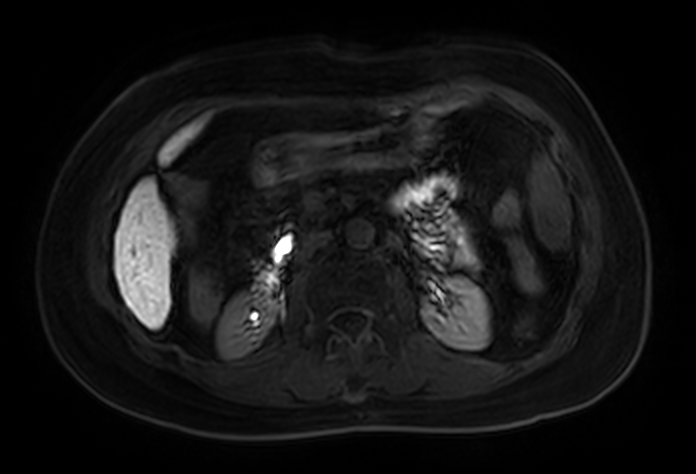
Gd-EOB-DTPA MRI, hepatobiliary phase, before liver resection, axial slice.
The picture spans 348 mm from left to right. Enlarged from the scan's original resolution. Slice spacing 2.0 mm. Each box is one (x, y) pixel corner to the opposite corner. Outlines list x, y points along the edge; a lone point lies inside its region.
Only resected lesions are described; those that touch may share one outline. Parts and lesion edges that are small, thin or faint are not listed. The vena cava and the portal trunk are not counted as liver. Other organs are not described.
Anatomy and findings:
- Liver: outline 146,176 153,178 157,199 173,236 167,258 169,307 157,327 146,325 134,313 122,295 116,275 120,220 130,194 and outline 206,112 211,112 211,115 205,122 205,125 202,125 201,129 195,134 195,137 190,139 185,144 185,147 171,161 167,163 158,163 158,150 164,145 164,142 182,126 193,122 198,116
- Spleen: outline 538,152 541,152 555,168 559,185 565,192 565,199 569,204 571,237 565,247 552,245 540,233 534,217 534,192 530,187 530,174 534,167 534,156
- Right paraspinal muscle group: outline 294,348 321,350 325,359 339,368 339,387 333,395 306,399 286,389 289,401 258,401 222,387 212,377 224,370 255,366
- Left paraspinal muscle group: outline 402,338 425,342 426,348 435,348 442,358 495,362 501,375 467,395 444,395 430,387 429,381 409,395 386,395 368,381 366,364 387,362 387,369 391,370 400,359 398,340
No lesion that was later resected is cut by this slice.